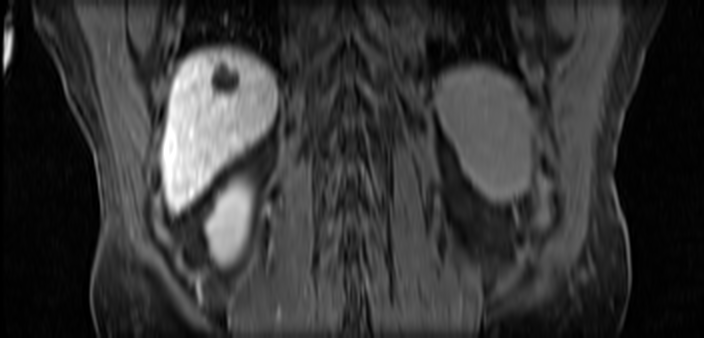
Gadoxetic acid (Gd-EOB-DTPA) enhanced liver MRI, hepatobiliary phase, coronal reformat.
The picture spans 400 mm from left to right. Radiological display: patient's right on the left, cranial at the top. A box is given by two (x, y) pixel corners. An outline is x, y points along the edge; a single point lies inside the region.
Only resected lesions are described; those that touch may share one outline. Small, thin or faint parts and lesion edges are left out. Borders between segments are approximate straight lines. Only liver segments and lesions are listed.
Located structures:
- Segment VI: outline (167, 116) (270, 116) (271, 125) (256, 142) (217, 170) (192, 205) (187, 205) (184, 210) (169, 210) (162, 194) (166, 186) (160, 172)
- Segment VII: outline (204, 48) (237, 48) (239, 53) (248, 53) (262, 63) (277, 91) (272, 116) (168, 115) (168, 91) (174, 75) (191, 53) (202, 53)
No resected lesion lies on this slice.